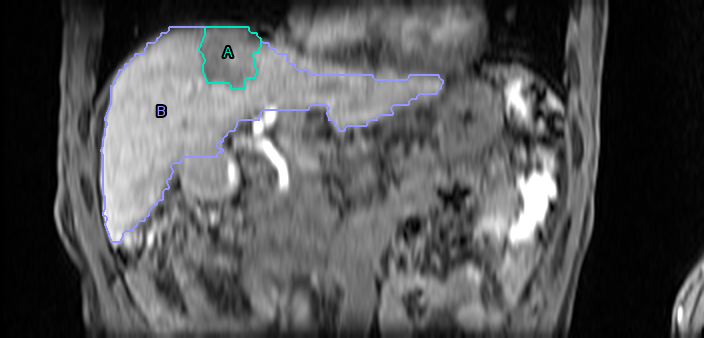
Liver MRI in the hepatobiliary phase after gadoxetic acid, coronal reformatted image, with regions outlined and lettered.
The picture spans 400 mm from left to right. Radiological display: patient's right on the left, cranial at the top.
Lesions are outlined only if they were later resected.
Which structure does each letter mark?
A: lesion (later resected)
B: liver